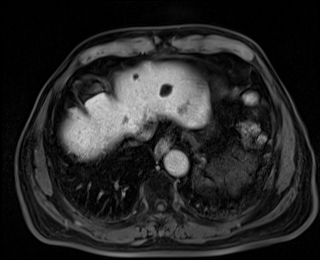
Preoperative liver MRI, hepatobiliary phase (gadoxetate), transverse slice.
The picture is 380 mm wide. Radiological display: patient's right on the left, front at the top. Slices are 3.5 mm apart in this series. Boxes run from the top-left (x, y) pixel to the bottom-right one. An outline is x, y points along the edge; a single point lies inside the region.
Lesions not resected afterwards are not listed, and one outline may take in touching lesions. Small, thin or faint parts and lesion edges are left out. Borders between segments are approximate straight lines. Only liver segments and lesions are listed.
{"segment II (left lateral section, superior)": "outline 163,62 190,64 197,68 203,75 207,84 210,103 210,118 208,123 203,127 191,128 183,126 154,111 146,113 149,91 152,83 153,63 158,64", "segment IV (left medial section)": "outline 144,61 152,63 151,83 148,91 146,110 138,125 131,131 125,133 85,102 100,94 112,97 115,94 115,86 113,82 114,72 132,68", "segment VII (right posterior section, superior)": "outline 101,141 110,141 110,143 103,147 97,153 94,153 88,156 76,155 66,146 66,144 71,143", "segment VIII (right anterior section, superior)": "outline 86,104 124,133 115,140 64,143 62,133 69,116 69,112 74,108 82,110"}
This slice passes through no resected lesion.